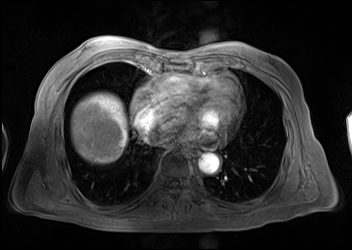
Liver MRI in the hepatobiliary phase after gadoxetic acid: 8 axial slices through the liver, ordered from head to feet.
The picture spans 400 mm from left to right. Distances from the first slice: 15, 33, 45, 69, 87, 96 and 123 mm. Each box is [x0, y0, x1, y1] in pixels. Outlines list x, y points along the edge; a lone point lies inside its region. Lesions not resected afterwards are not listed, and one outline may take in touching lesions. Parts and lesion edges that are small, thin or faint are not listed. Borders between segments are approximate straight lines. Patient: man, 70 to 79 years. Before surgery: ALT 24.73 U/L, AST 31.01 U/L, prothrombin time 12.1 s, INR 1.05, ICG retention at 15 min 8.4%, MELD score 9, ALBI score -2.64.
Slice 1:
Cuts segments IV, VII and VIII. Lesion at [71, 102, 123, 158], located in segment VIII, 71 mm across on this slice, darker than the surrounding parenchyma.
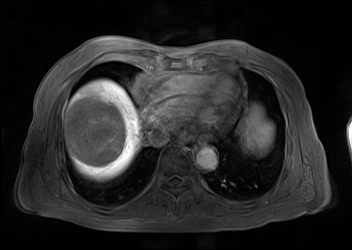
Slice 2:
Cuts segments IV, VII and VIII. Lesion at [65, 95, 125, 167], lying in segment VIII with extension into segment VII, measuring 87 mm on this slice, darker than the surrounding parenchyma.
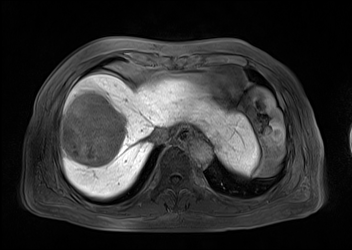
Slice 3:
Cuts segments II, IV, VII and VIII. Lesion at [60, 91, 126, 166], located in segment VIII with extension into segment VII, measuring 88 mm on this slice, hypointense to the surrounding liver.
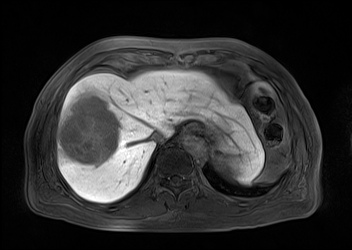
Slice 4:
Cuts segments I, II, IV, VII and VIII. Lesion at [58, 94, 121, 166], located in segment VIII, extending into segment VII, longest diameter 85 mm here, hypointense to the surrounding liver.
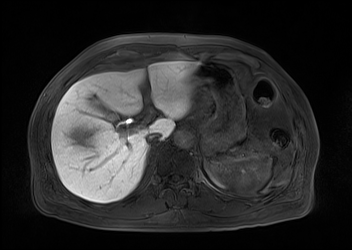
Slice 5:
Cuts segments I, III, IV, V and VI. Lesion at [69, 125, 97, 147], located in segment V, 34 mm across on this slice, darker than the surrounding parenchyma.
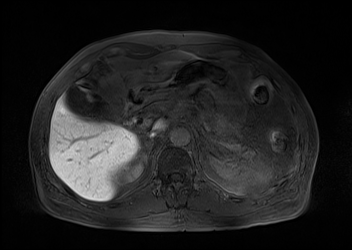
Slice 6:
Cuts segments V and VI.
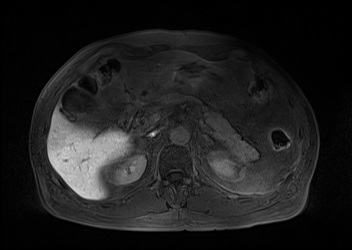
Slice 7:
Cuts segments V and VI.
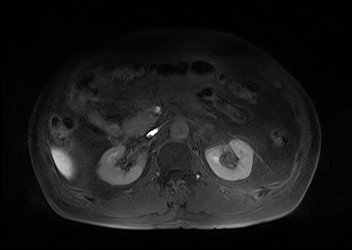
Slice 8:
Cuts the liver.
Impression: lesion in segment VIII with extension into segment VII, up to 90 mm across; later resected. Histology of the resected specimen: hepatocellular carcinoma.
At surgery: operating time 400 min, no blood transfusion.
No post-hepatectomy liver failure of grade B or C was recorded.